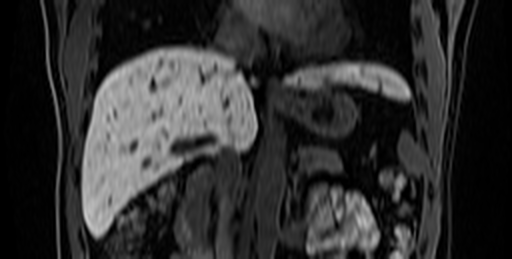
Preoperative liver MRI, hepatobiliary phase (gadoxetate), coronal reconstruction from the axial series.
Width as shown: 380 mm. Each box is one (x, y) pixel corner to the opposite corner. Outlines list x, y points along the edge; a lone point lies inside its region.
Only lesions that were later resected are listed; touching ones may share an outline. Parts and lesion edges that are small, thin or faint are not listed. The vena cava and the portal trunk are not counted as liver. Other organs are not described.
Findings:
- Liver: (82, 45) to (261, 238) and (286, 61) to (411, 100)
- Spleen: (398, 134) to (419, 173)
No lesion that was later resected is cut by this slice.